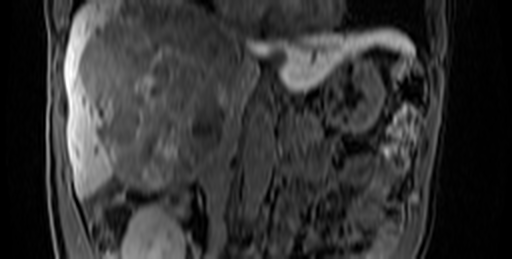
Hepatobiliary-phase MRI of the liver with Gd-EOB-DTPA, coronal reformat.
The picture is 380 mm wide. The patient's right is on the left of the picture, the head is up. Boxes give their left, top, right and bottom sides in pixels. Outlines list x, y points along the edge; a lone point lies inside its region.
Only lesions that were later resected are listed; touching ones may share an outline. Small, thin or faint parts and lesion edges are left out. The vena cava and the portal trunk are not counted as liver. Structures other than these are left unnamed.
The liver is seen at box left=66, top=0, right=259, bottom=197 and outline (381, 24) (390, 24) (410, 36) (417, 59) (405, 60) (399, 48) (344, 52) (332, 72) (321, 74) (323, 83) (312, 88) (289, 88) (284, 83) (288, 75) (284, 69) (292, 67) (292, 57) (284, 51) (287, 44) (272, 44) (259, 52) (248, 43) (291, 40) (293, 36) (345, 36) (347, 32) (373, 32). Focal liver lesion: left=80, top=0, right=241, bottom=193, measuring 148 mm on this slice, darker than the surrounding parenchyma.